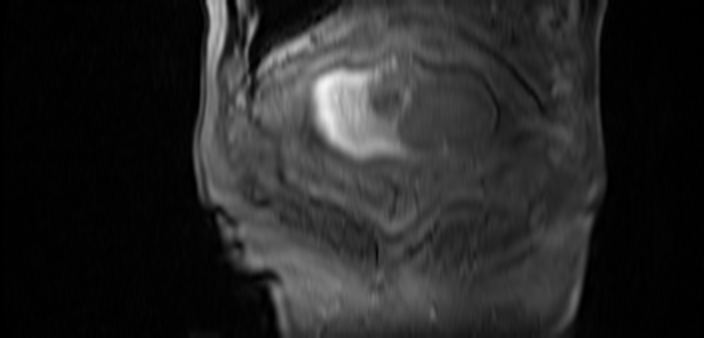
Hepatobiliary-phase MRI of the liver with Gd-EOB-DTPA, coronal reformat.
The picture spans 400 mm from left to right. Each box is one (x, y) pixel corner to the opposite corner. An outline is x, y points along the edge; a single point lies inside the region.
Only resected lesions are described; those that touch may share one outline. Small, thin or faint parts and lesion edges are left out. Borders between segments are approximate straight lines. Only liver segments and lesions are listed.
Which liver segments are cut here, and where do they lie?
Segment II (left lateral section, superior) is seen at outline 395,53 414,53 415,61 422,63 429,74 434,70 440,74 443,69 460,69 463,74 474,74 487,93 495,96 497,115 334,115 338,69 372,69 375,63 384,63. Segment III (left lateral section, inferior): outline 331,116 498,116 499,120 495,135 488,142 479,143 475,157 419,157 416,163 345,163 342,157 336,157 330,146 334,138 326,122. Segment IV (left medial section) is seen at outline 329,69 337,69 335,75 335,104 333,107 333,115 329,117 329,120 327,120 324,125 322,101 316,91 318,88 318,80 322,79. The liver lesion lies at outline 395,53 414,53 415,72 427,79 468,74 475,80 491,107 491,130 478,152 465,157 407,152 394,130 396,122 370,114 364,104 366,85 378,83 378,70 390,69, located in segment II, partly also segment III, 75 mm across on this slice, darker than the surrounding parenchyma.